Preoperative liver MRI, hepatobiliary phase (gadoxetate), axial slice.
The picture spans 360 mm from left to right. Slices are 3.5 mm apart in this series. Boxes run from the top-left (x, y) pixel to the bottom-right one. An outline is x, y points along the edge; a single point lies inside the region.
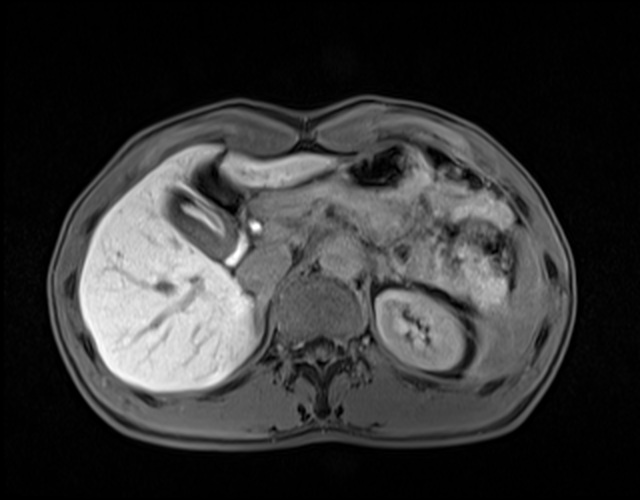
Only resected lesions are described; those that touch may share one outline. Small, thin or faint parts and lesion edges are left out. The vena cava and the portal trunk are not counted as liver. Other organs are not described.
The liver lies at (76, 144) to (255, 391) and (220, 150) to (339, 189). The spleen occupies outline 520,228 525,228 537,254 541,276 539,319 529,338 527,351 517,365 472,379 468,370 480,353 478,322 497,318 514,303 514,294 520,289 520,254 514,237.
This slice passes through no resected lesion.